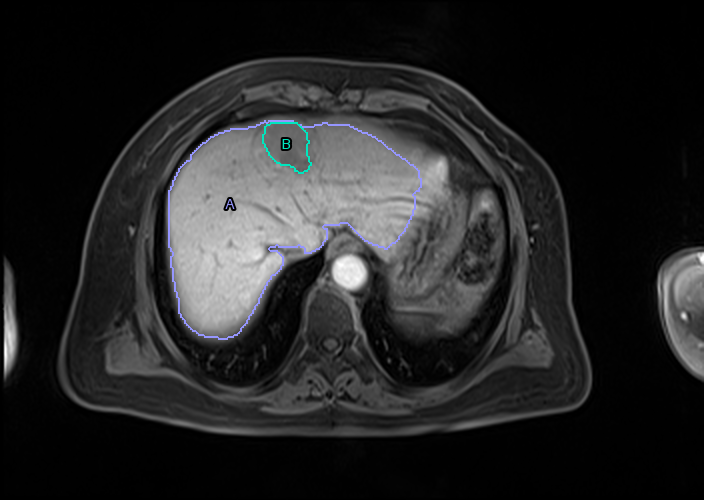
Gd-EOB-DTPA MRI, hepatobiliary phase, before liver resection, transverse slice, with lettered outlines.
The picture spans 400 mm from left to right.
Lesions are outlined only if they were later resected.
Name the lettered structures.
A: liver
B: liver lesion (later resected)